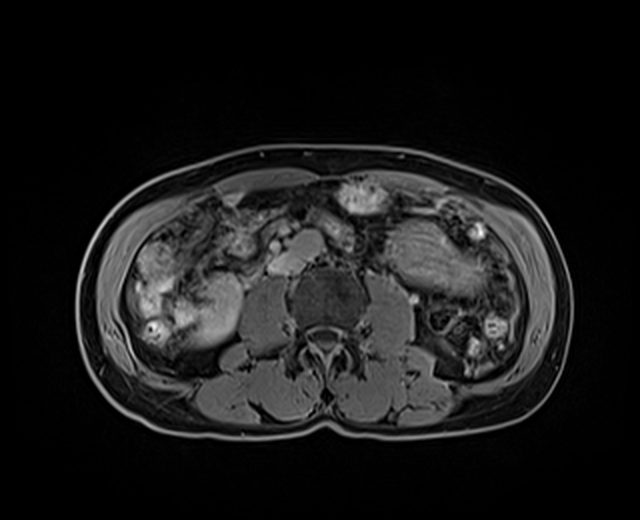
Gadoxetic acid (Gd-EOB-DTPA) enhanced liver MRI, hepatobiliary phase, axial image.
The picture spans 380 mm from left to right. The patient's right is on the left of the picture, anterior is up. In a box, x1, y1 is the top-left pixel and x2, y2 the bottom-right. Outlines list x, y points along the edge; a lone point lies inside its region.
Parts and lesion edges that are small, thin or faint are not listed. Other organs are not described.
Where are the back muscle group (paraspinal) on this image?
The right back muscle group (paraspinal) lies at outline 280,360 286,378 293,380 302,370 309,370 317,380 317,407 305,415 282,419 254,403 251,407 259,416 257,423 230,421 208,415 198,403 198,392 204,384. The left back muscle group (paraspinal) lies at outline 370,362 383,364 404,378 429,376 439,380 451,390 451,407 435,421 407,427 398,425 400,412 395,409 381,419 350,417 336,399 334,382 344,372 363,380 364,368.